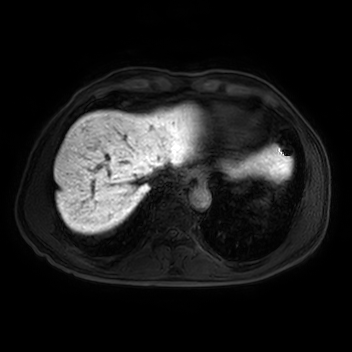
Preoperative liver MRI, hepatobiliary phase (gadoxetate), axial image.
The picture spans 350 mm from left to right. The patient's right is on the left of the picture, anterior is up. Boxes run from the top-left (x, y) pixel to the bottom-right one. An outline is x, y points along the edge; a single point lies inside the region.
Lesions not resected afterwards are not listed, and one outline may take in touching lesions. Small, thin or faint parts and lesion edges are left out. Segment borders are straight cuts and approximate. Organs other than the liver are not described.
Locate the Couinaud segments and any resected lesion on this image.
Segment II occupies outline 183,104 194,105 200,111 190,135 191,150 189,155 177,164 168,161 165,162 159,147 154,113 and outline 272,146 276,147 279,152 285,154 291,159 291,166 287,178 276,180 263,172 260,174 234,176 224,170 223,167 225,164 238,163 249,156 258,154. Segment IV: outline 98,111 118,111 135,115 154,114 158,147 164,162 161,165 151,168 105,142 79,121 84,117. Segment VII occupies outline 132,182 136,182 139,185 145,184 148,189 125,217 112,227 99,232 82,232 71,228 64,220 57,202 57,195 60,191 80,191. Segment VIII occupies outline 77,122 105,143 131,159 145,165 151,170 136,181 113,183 80,190 60,190 60,186 54,174 55,161 69,130.
No resected lesion lies on this slice.